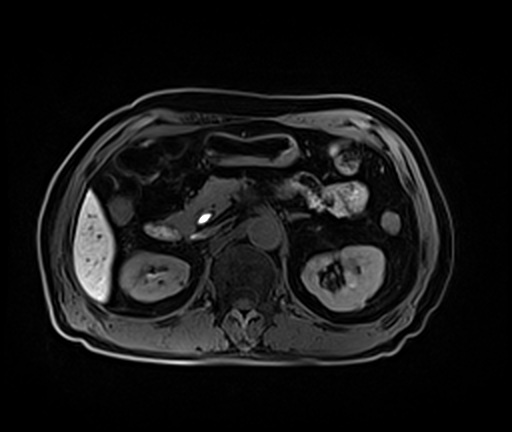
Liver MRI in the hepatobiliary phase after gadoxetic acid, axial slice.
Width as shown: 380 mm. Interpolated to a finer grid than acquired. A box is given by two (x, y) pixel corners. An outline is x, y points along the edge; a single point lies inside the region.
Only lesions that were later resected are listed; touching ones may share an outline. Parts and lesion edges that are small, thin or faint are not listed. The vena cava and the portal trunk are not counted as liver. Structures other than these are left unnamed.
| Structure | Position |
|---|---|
| liver | outline (88, 192) (97, 200) (103, 219) (111, 232) (113, 244) (113, 255) (109, 264) (109, 289) (105, 299) (101, 301) (92, 297) (82, 287) (74, 267) (74, 240) (78, 216) |
| right paraspinal muscle group | outline (192, 308) (209, 310) (218, 328) (235, 320) (239, 326) (237, 343) (224, 335) (227, 349) (221, 351) (152, 351) (124, 345) (106, 331) (110, 322) (173, 328) (180, 316) |
| left paraspinal muscle group | outline (274, 314) (291, 314) (303, 318) (324, 332) (367, 335) (363, 341) (348, 347) (345, 351) (270, 351) (263, 339) (252, 339) (250, 326) (254, 322) (271, 324) |